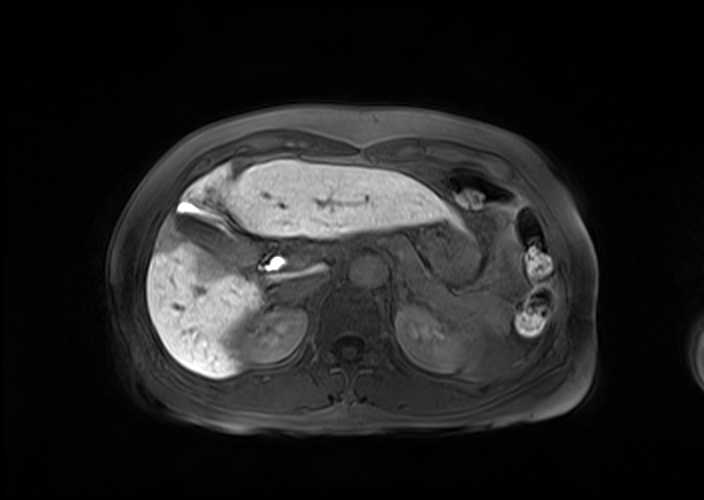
Preoperative liver MRI, hepatobiliary phase (gadoxetate), axial slice.
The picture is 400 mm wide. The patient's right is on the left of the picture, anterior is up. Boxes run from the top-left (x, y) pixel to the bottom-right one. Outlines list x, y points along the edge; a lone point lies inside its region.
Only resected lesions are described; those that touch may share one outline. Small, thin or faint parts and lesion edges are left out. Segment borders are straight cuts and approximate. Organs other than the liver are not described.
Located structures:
- Segment III: outline 278,160 401,174 435,194 461,218 461,223 420,221 346,231 329,237 260,235 248,231 226,205 230,186 244,170
- Segment IV: (216, 178)
- Segment V: outline 168,220 173,222 175,231 182,238 205,252 224,272 253,284 257,293 148,305 148,268 154,257 158,234
- Segment VI: outline 240,296 257,296 257,301 225,336 225,349 235,362 235,371 225,377 210,377 180,363 160,339 148,307
No resected lesion lies on this slice.